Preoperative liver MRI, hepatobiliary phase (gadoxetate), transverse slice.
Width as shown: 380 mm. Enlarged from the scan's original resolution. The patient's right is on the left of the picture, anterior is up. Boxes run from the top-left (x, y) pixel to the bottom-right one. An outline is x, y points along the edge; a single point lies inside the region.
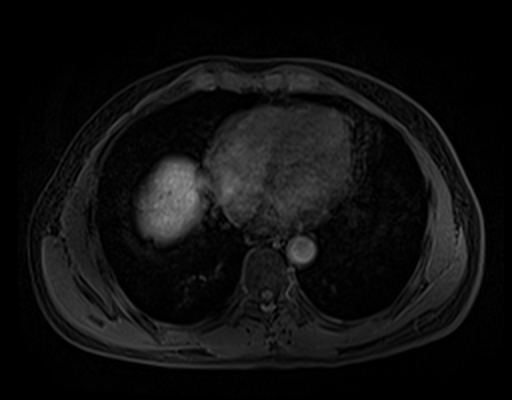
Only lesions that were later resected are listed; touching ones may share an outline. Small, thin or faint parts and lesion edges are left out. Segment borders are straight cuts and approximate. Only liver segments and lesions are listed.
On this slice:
- Segment 4: outline 168,160 185,160 193,166 195,173 203,180 203,185 201,186 199,193 192,191 189,187 182,185 179,181 172,179 169,175 166,175 160,171 160,166
- Segment 8: outline 158,170 195,192 201,202 199,215 191,223 163,237 154,237 146,233 140,227 138,219 140,196
No resected lesion lies on this slice.